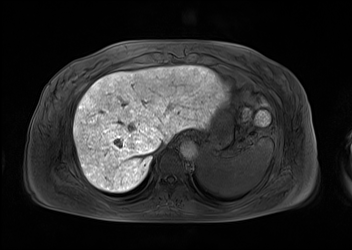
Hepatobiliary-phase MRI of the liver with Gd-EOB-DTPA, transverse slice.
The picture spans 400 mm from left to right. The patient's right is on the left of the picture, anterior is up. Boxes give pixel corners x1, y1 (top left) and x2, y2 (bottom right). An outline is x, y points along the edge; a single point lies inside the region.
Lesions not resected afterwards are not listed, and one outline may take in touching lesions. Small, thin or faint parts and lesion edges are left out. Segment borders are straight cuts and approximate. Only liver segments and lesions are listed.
Segment I is seen at (166, 136). Segment II lies at (192, 95). Segment IV lies at (134, 97). Segment VII lies at (120, 176). Segment VIII: (99, 139).
No lesion that was later resected is cut by this slice.